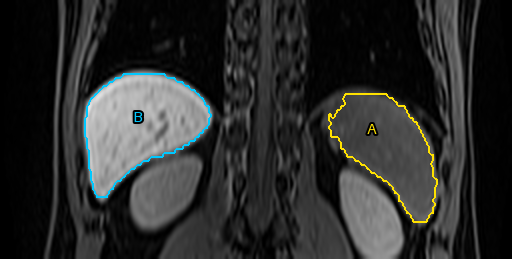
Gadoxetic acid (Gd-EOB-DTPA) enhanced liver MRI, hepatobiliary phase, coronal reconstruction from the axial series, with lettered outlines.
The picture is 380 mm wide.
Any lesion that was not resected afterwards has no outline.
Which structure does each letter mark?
A: spleen
B: liver